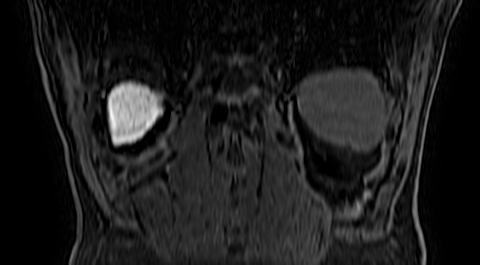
Preoperative liver MRI, hepatobiliary phase (gadoxetate), coronal reconstruction from the axial series.
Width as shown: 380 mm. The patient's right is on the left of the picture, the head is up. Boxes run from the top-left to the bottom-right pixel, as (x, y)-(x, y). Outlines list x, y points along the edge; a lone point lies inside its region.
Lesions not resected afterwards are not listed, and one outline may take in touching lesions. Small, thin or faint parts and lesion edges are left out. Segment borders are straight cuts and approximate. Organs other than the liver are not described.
Segment VI (right posterior section, inferior) occupies (108, 96)-(161, 143). Segment VII (right posterior section, superior) is seen at (111, 83)-(154, 95).
No lesion that was later resected is cut by this slice.